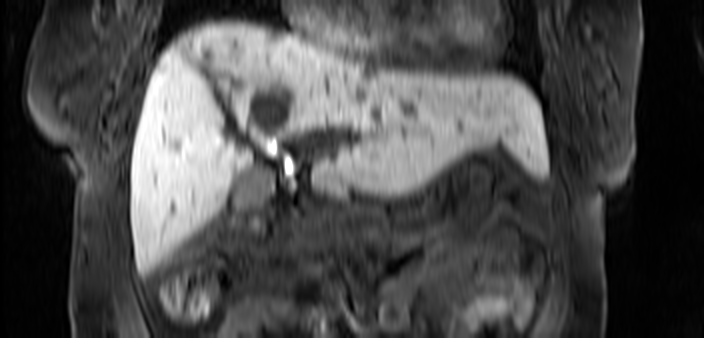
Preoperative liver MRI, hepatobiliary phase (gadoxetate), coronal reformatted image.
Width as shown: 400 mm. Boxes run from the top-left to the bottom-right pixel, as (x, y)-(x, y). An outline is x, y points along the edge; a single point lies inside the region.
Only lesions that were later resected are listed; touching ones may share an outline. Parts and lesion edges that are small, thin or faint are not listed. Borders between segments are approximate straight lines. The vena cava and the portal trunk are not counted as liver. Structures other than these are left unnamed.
Liver: outline (203, 21) (256, 21) (273, 37) (314, 42) (335, 58) (389, 74) (510, 74) (543, 112) (547, 178) (527, 173) (497, 136) (398, 200) (358, 194) (350, 184) (349, 194) (316, 194) (314, 165) (319, 158) (331, 163) (356, 133) (275, 136) (249, 149) (205, 225) (143, 279) (130, 220) (132, 133) (152, 64). The lesion is seen at outline (200, 48) (215, 48) (215, 51) (210, 57) (197, 57) (196, 54) (200, 51) and outline (253, 90) (262, 90) (271, 100) (278, 100) (283, 107) (283, 120) (274, 131) (265, 131) (252, 120) (250, 101) (254, 98), in segment VIII, partly also segment IV, measuring 26 mm on this slice (largest piece), hypointense to the surrounding liver.